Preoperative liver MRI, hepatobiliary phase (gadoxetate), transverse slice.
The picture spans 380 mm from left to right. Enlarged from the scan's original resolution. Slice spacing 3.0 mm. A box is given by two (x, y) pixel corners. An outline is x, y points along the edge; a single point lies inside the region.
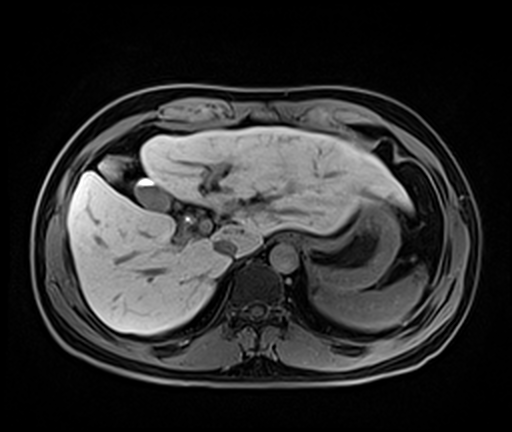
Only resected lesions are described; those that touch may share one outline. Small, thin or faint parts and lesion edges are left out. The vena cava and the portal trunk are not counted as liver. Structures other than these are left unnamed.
The liver lies at (68, 124)-(415, 333). The spleen lies at outline (420, 266) (425, 268) (427, 281) (417, 301) (401, 319) (396, 319) (385, 327) (352, 327) (322, 311) (314, 303) (318, 292) (324, 290) (338, 296) (359, 296) (387, 290) (392, 284) (417, 272).
No resected lesion lies on this slice.